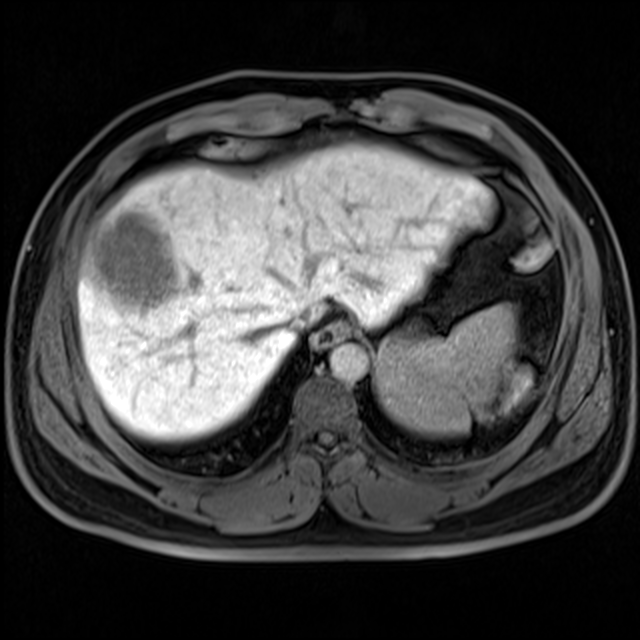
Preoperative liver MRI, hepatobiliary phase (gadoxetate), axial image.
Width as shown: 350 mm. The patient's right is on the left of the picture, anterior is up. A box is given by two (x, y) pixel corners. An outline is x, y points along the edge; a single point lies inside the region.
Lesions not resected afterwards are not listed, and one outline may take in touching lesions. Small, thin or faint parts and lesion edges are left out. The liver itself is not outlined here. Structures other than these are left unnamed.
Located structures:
- Spleen: (378, 308)-(515, 431)
- Lesion: (80, 204)-(189, 317); longest diameter 66 mm here